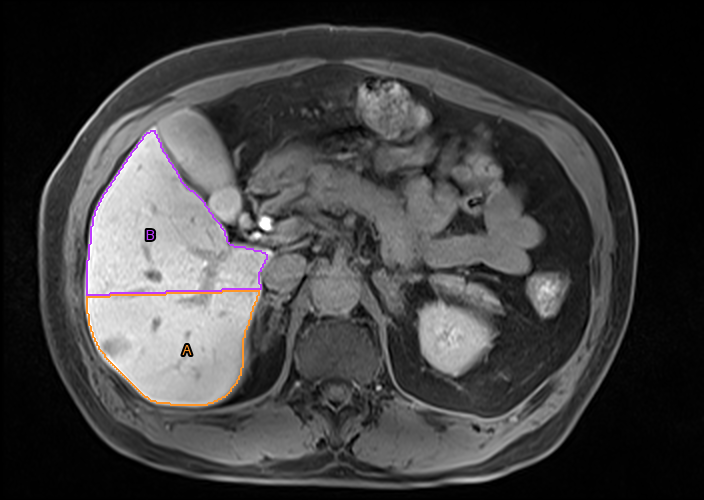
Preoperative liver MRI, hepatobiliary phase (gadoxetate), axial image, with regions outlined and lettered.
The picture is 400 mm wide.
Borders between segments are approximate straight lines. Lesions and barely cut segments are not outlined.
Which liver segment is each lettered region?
A: Couinaud segment VI
B: Couinaud segment V